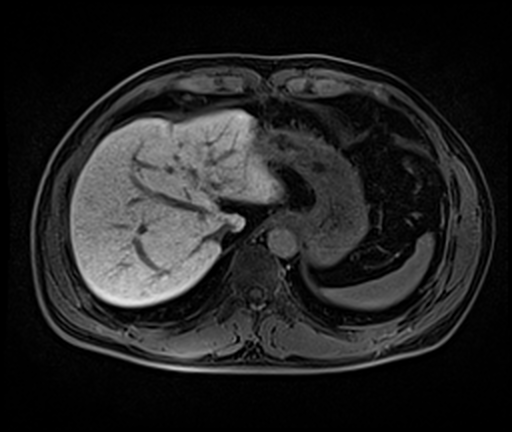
Liver MRI in the hepatobiliary phase after gadoxetic acid, axial slice.
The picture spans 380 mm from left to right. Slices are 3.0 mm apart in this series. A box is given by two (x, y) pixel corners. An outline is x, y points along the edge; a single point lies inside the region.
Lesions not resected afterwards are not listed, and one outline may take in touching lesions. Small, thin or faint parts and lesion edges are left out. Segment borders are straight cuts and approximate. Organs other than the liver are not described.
Segment I occupies outline (220, 212) (235, 212) (236, 214) (243, 216) (245, 218) (245, 225) (239, 231) (236, 231) (231, 225) (228, 225) (227, 223) (224, 223) (223, 225) (218, 225) (218, 220) (216, 219) (216, 216). Segment II is seen at outline (224, 110) (245, 112) (253, 120) (253, 149) (261, 156) (267, 173) (277, 182) (277, 195) (273, 199) (244, 201) (220, 197) (214, 201) (200, 177) (196, 162) (180, 135) (178, 124). Segment IV occupies outline (142, 118) (159, 118) (168, 124) (177, 124) (179, 135) (195, 162) (199, 177) (219, 208) (219, 213) (215, 217) (92, 159) (94, 150) (108, 134). Segment VII occupies outline (204, 238) (209, 238) (219, 246) (219, 253) (207, 271) (187, 289) (155, 303) (118, 305) (106, 301) (86, 283) (80, 271) (80, 268) (86, 266). Segment VIII: outline (90, 158) (213, 216) (219, 227) (203, 239) (78, 267) (70, 235) (70, 204) (76, 182).
No resected lesion lies on this slice.